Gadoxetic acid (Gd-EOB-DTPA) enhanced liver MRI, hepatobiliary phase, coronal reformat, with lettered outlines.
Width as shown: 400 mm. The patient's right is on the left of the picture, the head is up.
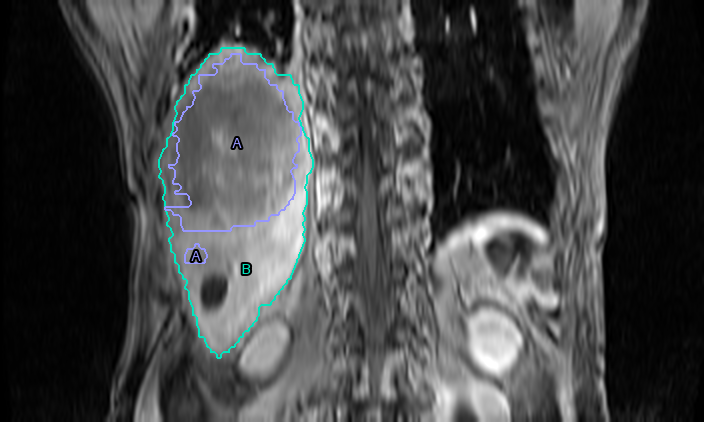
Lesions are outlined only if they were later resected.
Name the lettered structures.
A: hepatic lesion (later resected)
B: liver